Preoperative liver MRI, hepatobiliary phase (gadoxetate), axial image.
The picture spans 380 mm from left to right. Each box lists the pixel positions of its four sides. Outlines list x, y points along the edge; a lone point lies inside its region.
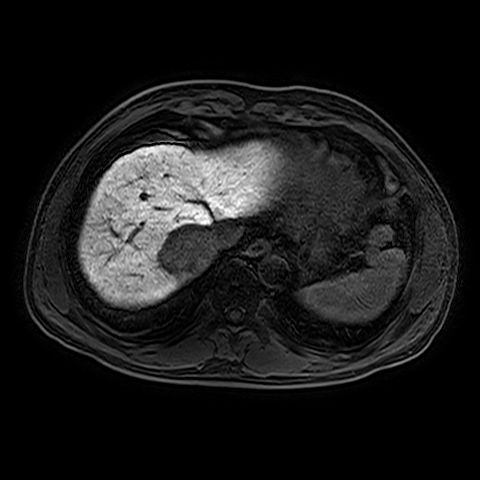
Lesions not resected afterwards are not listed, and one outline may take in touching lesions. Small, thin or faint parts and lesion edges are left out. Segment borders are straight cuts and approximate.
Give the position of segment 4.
Outline (160, 145) (179, 146) (191, 152) (201, 152) (211, 211) (204, 201) (200, 202) (207, 209) (210, 218) (125, 157) (141, 148).
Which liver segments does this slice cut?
Segments 2, 4, 7 and 8.
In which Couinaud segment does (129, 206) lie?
Segment 8.
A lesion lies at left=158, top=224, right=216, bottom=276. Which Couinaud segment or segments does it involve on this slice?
Segment 7 with extension into segment 8.
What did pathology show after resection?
Hepatocellular carcinoma.